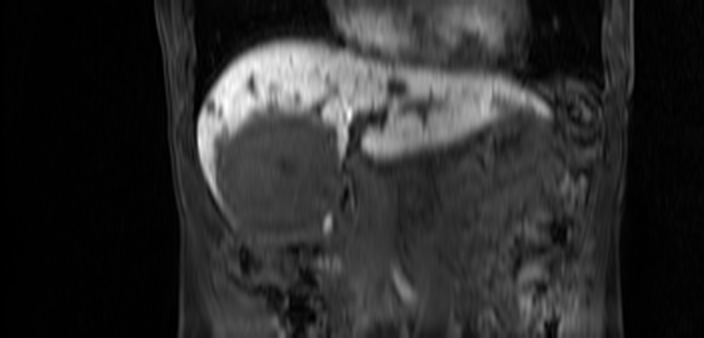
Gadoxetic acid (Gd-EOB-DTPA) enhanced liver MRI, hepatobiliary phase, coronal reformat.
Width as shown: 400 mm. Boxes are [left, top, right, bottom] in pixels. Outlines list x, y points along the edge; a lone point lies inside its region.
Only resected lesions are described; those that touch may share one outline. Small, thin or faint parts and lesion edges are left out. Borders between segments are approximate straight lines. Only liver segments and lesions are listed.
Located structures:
- Segment I: (374, 143)
- Segment II: (426, 97)
- Segment III: (401, 140)
- Segment IV: (351, 85)
- Segment V: (269, 180)
- Segment VIII: (280, 84)
- Liver lesion: [208, 111, 343, 237]; lying in segment V, extending into segment IV; longest diameter 85 mm here; hypointense relative to the liver